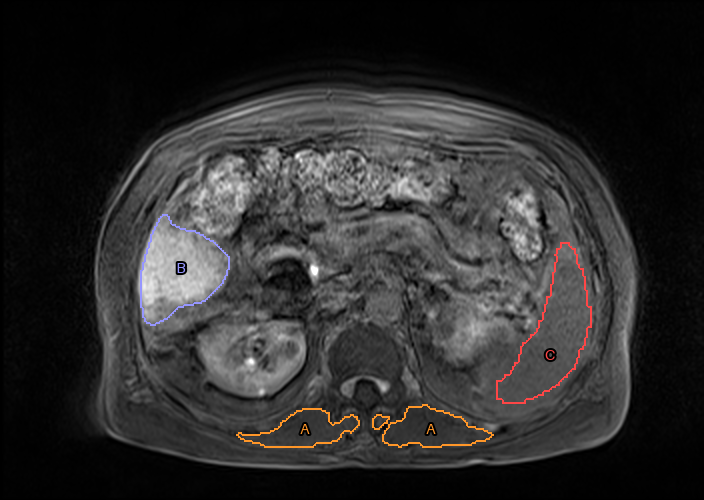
Hepatobiliary-phase MRI of the liver with Gd-EOB-DTPA, axial slice, with regions outlined and lettered.
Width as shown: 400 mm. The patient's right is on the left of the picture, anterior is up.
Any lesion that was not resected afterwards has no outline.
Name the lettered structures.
A: paraspinal muscle group
B: liver
C: spleen